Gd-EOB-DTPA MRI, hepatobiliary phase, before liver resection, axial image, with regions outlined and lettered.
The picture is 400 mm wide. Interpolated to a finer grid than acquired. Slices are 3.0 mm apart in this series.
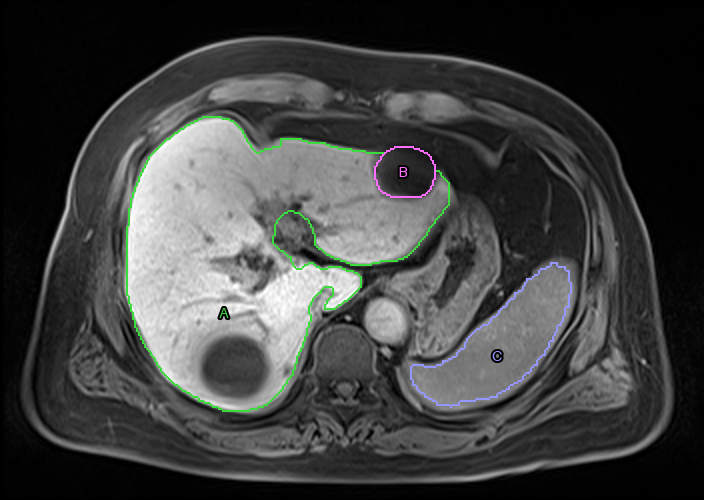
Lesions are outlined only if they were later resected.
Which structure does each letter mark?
A: liver
B: liver lesion (later resected)
C: spleen